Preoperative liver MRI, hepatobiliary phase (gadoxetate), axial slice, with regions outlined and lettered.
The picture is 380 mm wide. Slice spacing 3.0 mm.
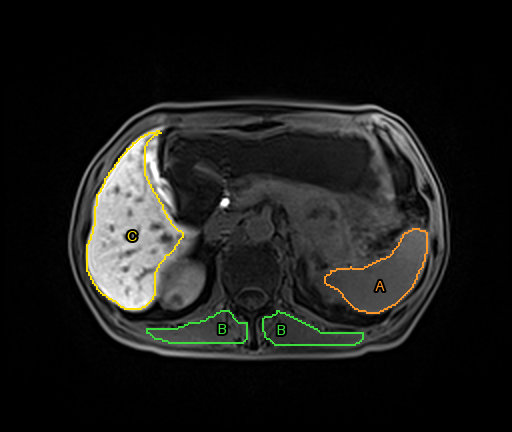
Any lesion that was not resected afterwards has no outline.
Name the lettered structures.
A: spleen
B: paraspinal musculature
C: liver